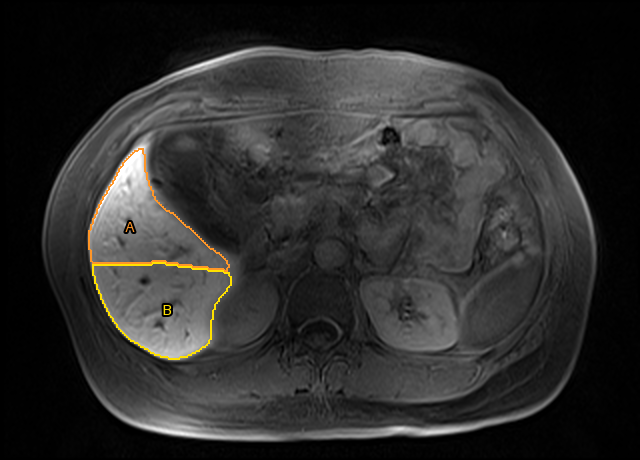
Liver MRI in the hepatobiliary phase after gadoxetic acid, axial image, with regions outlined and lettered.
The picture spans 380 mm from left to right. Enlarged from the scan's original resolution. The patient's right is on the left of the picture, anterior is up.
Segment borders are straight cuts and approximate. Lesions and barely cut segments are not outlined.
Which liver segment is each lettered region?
A: segment V (right anterior section, inferior)
B: segment VI (right posterior section, inferior)